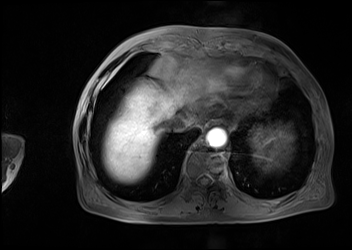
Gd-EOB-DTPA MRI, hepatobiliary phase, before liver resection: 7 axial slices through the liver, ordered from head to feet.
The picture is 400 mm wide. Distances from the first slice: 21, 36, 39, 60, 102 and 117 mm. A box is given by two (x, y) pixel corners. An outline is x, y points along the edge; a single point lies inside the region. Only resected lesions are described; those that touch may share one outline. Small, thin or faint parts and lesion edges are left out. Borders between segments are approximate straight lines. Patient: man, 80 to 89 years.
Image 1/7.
Seen here: segments II, IV, VII and VIII.
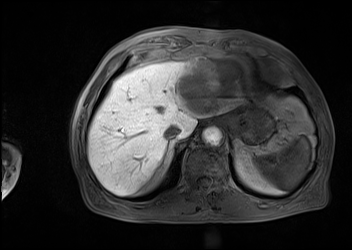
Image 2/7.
Seen here: segments I, II, IV, VII and VIII. Lesion at (179, 58)-(237, 114), located in segment II, longest diameter 72 mm here, hypointense relative to the liver.
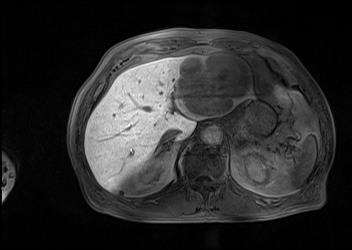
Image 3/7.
Seen here: segments I, II, IV, VII and VIII. Lesion at (175, 54)-(251, 117), in segment II, measuring 91 mm on this slice, hypointense relative to the liver.
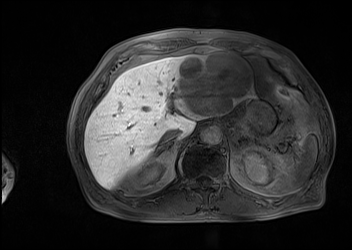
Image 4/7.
Seen here: segments I, II, IV, VII and VIII. Lesion at (178, 54)-(252, 116), in segment II, 85 mm across on this slice, darker than the surrounding parenchyma.
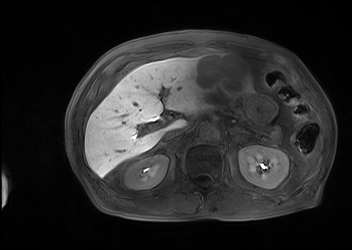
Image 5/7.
Seen here: segments I, III, IV, V and VI. Lesion at (195, 54)-(247, 108), in segment III, 68 mm across on this slice, hypointense relative to the liver.
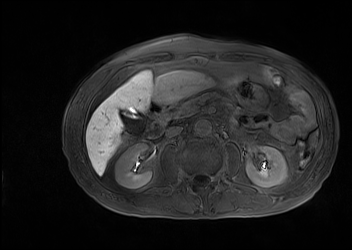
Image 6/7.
Seen here: segments III, IV, V and VI.
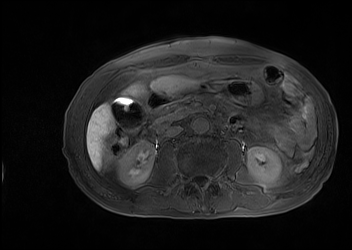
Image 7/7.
Seen here: segments III, IV, V and VI.
Impression: lesion in segment II, extending into segment III, up to 91 mm across; later resected. Histology of the resected specimen: hepatocellular carcinoma. Non-tumoral liver on pathology: fibrosis or cirrhosis.